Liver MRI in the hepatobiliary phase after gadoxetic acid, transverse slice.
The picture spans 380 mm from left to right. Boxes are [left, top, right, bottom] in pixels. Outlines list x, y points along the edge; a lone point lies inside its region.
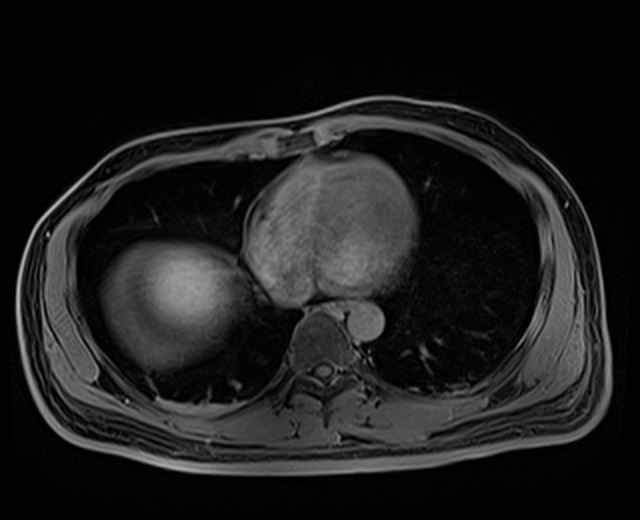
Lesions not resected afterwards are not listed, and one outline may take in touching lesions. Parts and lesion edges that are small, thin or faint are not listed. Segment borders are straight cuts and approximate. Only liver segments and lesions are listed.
Segment 8 lies at (184, 287).
No lesion that was later resected is cut by this slice.